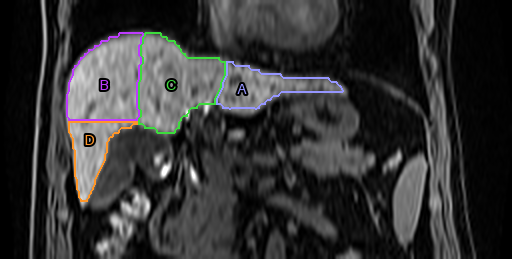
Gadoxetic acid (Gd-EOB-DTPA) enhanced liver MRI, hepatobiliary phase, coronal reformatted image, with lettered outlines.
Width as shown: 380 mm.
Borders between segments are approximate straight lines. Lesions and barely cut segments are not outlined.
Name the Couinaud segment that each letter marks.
A: segment II
B: segment VIII
C: segment IV
D: segment V